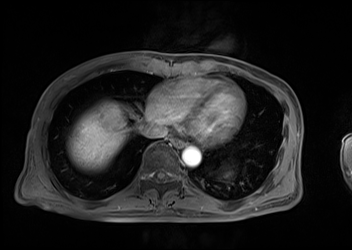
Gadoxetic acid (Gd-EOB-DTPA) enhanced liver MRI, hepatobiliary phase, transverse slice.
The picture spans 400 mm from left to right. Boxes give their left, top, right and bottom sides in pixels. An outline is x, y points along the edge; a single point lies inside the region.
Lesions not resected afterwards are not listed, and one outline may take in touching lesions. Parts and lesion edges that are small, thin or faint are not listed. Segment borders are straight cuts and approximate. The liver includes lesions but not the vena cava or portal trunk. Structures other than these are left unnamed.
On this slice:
- Liver: left=70, top=104, right=128, bottom=165
- Focal liver lesion: left=102, top=109, right=128, bottom=131; located in segment VIII; longest diameter 32 mm here